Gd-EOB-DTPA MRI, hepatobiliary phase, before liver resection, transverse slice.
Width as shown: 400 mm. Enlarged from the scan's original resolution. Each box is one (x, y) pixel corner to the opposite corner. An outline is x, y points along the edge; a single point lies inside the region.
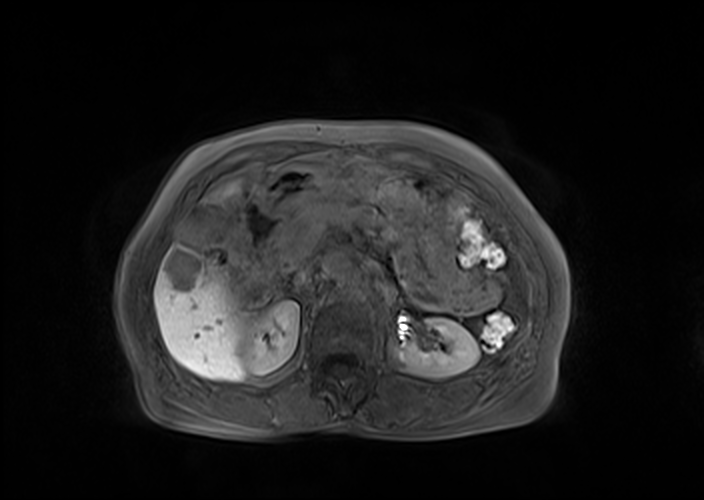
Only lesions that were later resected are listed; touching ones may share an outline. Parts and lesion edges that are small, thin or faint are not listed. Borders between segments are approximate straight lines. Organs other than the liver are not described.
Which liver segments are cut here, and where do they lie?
Segment V: (190, 289). Segment VI lies at (210, 349). Liver lesion: (164, 246) to (201, 293), lying in segment V, longest diameter 28 mm here, hypointense relative to the liver.